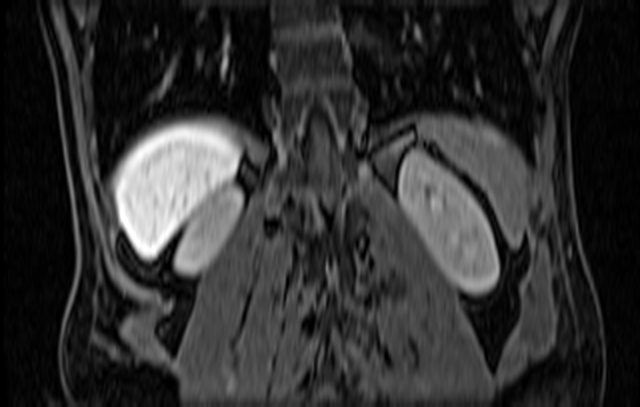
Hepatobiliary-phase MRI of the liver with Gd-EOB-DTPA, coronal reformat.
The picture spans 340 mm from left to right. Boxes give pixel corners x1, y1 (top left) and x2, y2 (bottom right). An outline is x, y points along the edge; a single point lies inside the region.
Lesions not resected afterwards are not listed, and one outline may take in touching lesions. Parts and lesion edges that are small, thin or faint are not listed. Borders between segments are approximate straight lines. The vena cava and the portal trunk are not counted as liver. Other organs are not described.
The liver is seen at x1=116 y1=124 x2=237 y2=259. The spleen lies at outline 443,124 458,124 461,130 470,130 481,141 490,141 495,153 504,153 515,165 517,179 525,187 525,219 516,248 502,230 502,221 486,187 464,169 457,169 442,151 438,131.
No lesion that was later resected is cut by this slice.